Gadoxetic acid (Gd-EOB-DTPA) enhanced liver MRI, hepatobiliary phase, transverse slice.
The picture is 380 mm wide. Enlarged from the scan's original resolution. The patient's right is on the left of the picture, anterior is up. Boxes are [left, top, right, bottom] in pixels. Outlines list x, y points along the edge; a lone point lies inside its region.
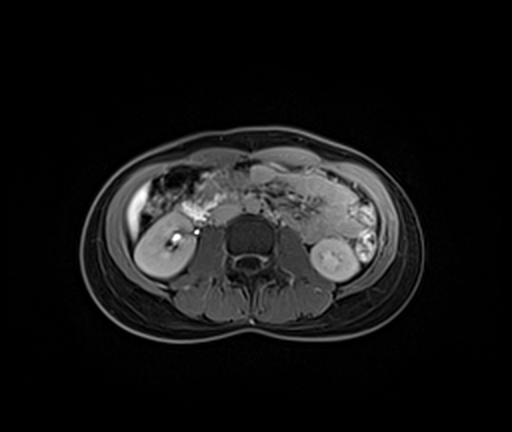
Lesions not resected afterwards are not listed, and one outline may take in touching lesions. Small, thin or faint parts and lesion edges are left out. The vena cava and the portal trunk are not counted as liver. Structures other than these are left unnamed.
The liver is seen at outline 142,188 145,188 145,201 143,202 143,205 141,206 139,213 137,214 137,231 135,232 135,235 134,235 132,233 132,230 130,229 130,220 128,219 128,208 130,207 130,204 132,203 134,196. The right paraspinal muscle group occupies [174, 284, 247, 321]. The left paraspinal muscle group lies at [258, 282, 331, 323].
No lesion that was later resected is cut by this slice.